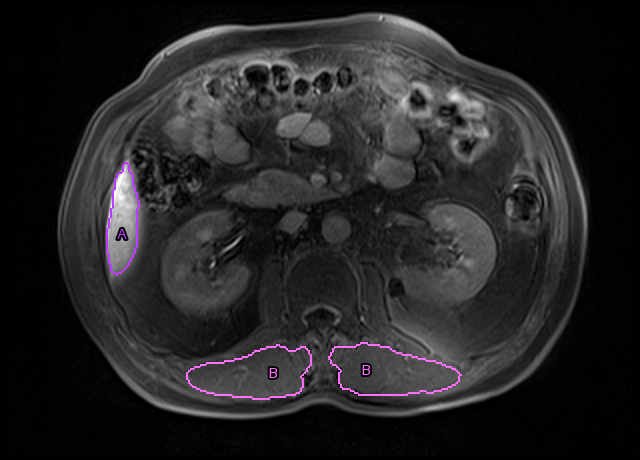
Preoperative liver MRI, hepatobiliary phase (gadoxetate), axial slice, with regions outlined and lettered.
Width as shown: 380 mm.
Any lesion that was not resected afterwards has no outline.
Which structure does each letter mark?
A: liver
B: paraspinal muscle group